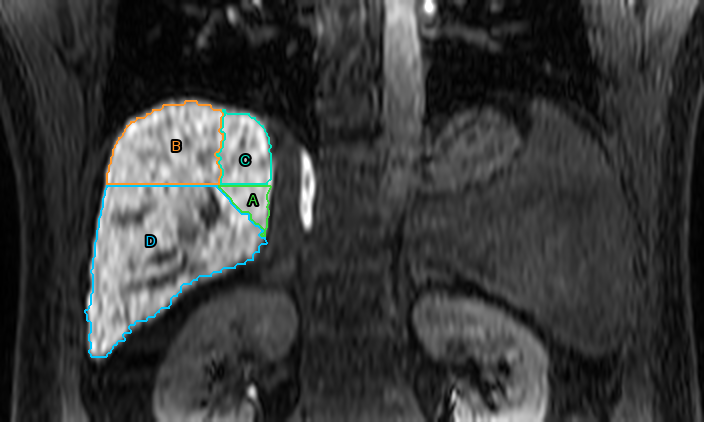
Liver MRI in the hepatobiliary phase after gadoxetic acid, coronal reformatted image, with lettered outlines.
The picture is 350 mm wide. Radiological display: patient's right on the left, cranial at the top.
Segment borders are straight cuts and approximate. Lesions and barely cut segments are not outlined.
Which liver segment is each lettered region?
A: segment 6
B: segment 8
C: segment 7
D: segment 5